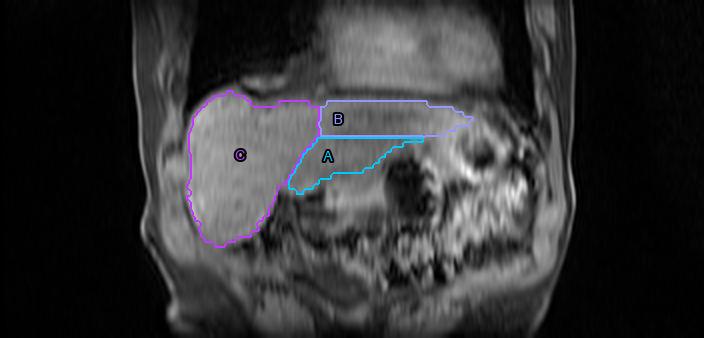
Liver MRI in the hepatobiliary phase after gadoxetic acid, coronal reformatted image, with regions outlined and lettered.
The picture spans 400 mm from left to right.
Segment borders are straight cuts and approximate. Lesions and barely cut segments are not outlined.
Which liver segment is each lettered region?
A: segment III
B: segment II
C: segment IV